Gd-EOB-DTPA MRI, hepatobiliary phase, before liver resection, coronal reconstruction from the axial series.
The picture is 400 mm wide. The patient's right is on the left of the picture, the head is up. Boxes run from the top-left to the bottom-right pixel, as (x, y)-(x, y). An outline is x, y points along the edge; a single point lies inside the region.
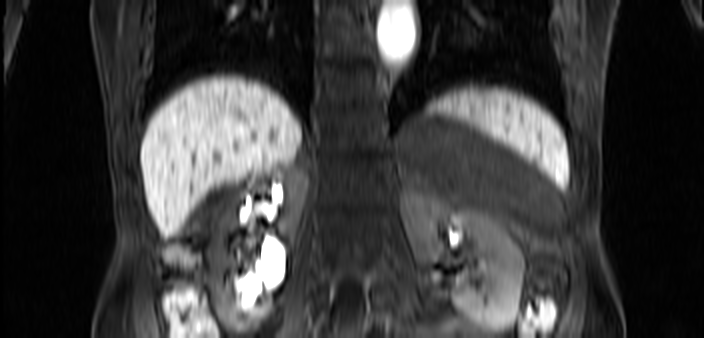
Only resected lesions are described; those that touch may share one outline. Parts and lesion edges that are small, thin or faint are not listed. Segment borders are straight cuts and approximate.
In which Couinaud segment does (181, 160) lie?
Segment VI (right posterior section, inferior).
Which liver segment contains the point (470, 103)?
Segment II (left lateral section, superior).
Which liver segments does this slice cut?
Segments II, III, VI and VII.
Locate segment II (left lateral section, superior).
(428, 85)-(549, 121).
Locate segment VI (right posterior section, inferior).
(142, 121)-(301, 237).
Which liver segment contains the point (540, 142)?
Segment III (left lateral section, inferior).